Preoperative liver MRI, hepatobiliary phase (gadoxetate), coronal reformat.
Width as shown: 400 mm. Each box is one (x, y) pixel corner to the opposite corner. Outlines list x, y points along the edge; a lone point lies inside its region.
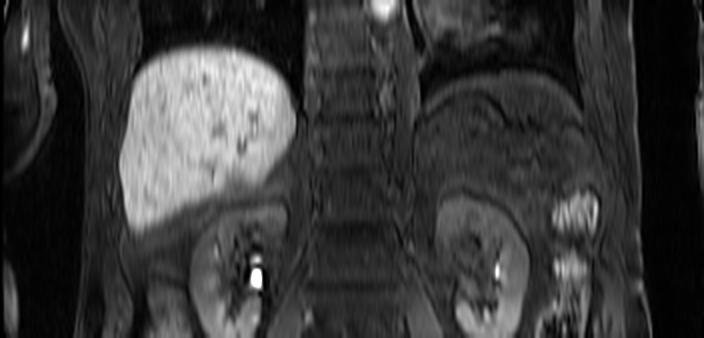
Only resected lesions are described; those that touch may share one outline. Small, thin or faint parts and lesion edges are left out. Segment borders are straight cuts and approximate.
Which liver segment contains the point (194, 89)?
Segment VII.
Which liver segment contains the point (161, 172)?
Segment VI.
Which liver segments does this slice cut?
Segments VI and VII.